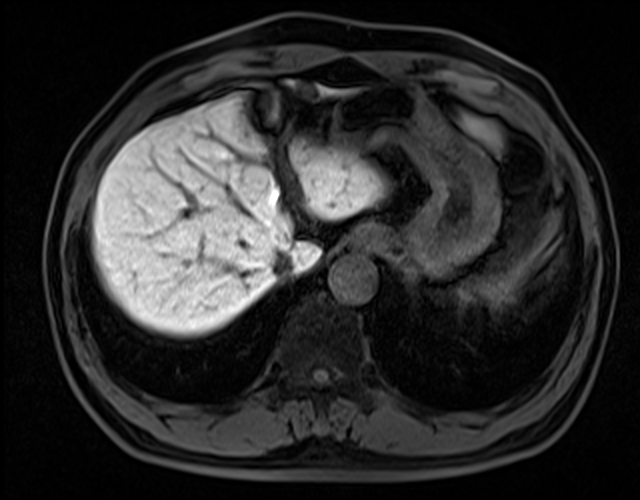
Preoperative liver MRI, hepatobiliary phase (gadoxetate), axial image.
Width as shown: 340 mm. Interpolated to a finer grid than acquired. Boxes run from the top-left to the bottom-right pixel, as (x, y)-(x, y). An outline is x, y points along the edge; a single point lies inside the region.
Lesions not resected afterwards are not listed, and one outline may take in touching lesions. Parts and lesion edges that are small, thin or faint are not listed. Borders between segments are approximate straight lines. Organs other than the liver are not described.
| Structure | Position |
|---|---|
| Couinaud segment I | outline (300, 240) (307, 240) (308, 242) (317, 244) (321, 248) (321, 257) (305, 271) (296, 275) (294, 273) (294, 266) (292, 265) (290, 254) (292, 253) (294, 244) |
| Couinaud segment III | outline (282, 78) (313, 80) (336, 88) (365, 89) (342, 95) (333, 101) (318, 105) (317, 103) (310, 103) (307, 99) (300, 97) (293, 89) (282, 85) (280, 83) and outline (302, 134) (322, 144) (349, 148) (371, 160) (389, 182) (387, 197) (337, 223) (324, 223) (310, 215) (306, 211) (302, 184) (286, 155) (290, 140) |
| Couinaud segment IV | outline (232, 92) (247, 92) (251, 96) (247, 104) (249, 123) (267, 142) (263, 157) (281, 188) (279, 207) (293, 220) (293, 247) (154, 125) |
| Couinaud segment VII | outline (92, 268) (271, 268) (275, 281) (225, 327) (199, 337) (174, 337) (134, 323) (104, 299) |
| Couinaud segment VIII | outline (148, 126) (155, 126) (214, 182) (273, 228) (291, 246) (291, 253) (280, 255) (271, 267) (92, 267) (86, 244) (96, 186) (120, 146) |
| hepatic lesion | (296, 80)-(317, 97); lying in Couinaud segment III; measuring 13 mm on this slice; hypointense relative to the liver |